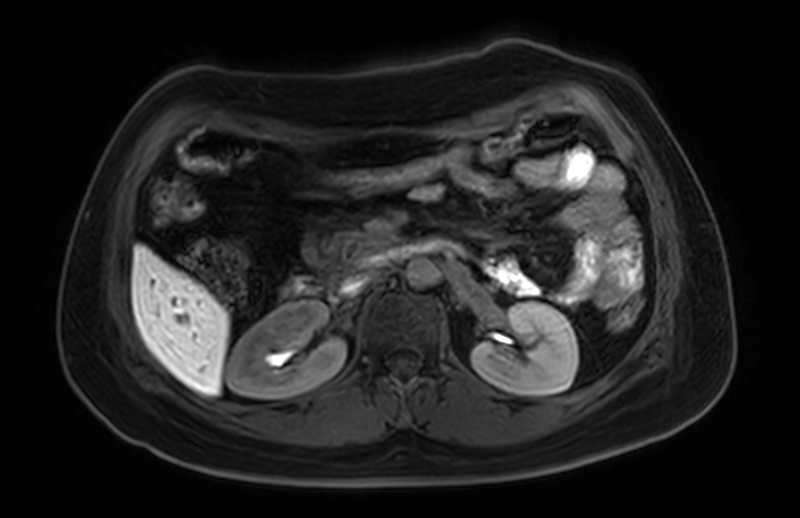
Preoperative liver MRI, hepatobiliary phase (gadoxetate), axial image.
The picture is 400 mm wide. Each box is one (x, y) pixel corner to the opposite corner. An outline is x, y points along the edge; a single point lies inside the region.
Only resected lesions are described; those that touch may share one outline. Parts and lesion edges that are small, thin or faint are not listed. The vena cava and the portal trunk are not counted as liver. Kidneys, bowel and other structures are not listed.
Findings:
- Liver: outline 136,246 147,248 172,270 201,286 227,316 217,393 204,393 184,383 148,347 132,301
- Right paraspinal muscle group: outline 340,390 361,390 366,404 375,404 380,390 393,392 399,400 399,411 383,420 379,435 342,437 339,443 270,433 246,421 250,414 262,412 293,410 309,414 316,398
- Left paraspinal muscle group: outline 452,384 467,388 474,396 507,404 512,412 563,404 563,413 551,425 511,443 470,445 455,435 432,437 426,431 427,421 416,423 410,400 420,388 431,386 437,392 439,406
This slice passes through no resected lesion.